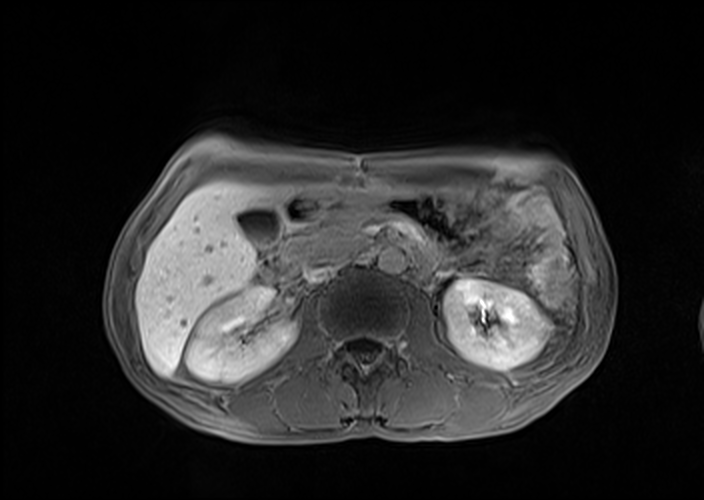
Preoperative liver MRI, hepatobiliary phase (gadoxetate), axial image.
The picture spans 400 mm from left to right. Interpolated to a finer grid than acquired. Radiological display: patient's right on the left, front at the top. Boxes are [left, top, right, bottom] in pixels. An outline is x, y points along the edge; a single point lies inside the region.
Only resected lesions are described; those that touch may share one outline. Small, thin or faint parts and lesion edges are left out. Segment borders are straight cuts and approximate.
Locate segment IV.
Outline 234,184 241,184 242,186 249,186 250,188 263,188 264,190 291,191 289,192 289,195 277,205 260,205 259,207 250,207.
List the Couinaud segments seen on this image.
Segments IV, V and VI.
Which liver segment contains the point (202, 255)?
Segment V.
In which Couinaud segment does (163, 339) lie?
Segment VI.